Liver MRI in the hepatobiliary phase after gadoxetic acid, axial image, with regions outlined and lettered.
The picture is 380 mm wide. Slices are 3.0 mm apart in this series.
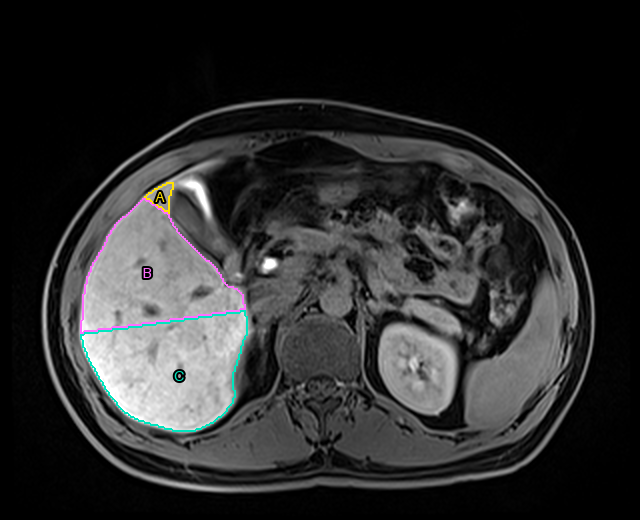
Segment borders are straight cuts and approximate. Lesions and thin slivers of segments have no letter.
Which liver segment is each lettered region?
A: S4
B: S5
C: S6